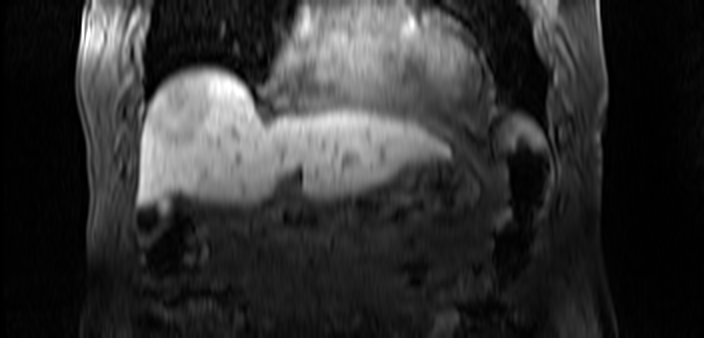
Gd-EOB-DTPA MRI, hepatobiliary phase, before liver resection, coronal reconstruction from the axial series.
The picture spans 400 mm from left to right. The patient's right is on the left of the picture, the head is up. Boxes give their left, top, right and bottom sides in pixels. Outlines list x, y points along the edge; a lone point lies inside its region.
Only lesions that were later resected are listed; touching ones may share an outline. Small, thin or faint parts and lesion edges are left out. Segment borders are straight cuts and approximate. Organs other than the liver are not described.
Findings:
- S2: outline (385, 116) (404, 116) (406, 121) (416, 121) (419, 127) (424, 127) (431, 137) (438, 137) (441, 143) (445, 143) (445, 146) (363, 147) (362, 143) (370, 143) (373, 137) (384, 137) (386, 135) (384, 130)
- S3: outline (361, 147) (446, 147) (451, 157) (417, 157) (414, 163) (405, 163) (380, 184) (355, 189) (353, 194) (335, 194) (332, 200) (313, 200) (306, 194) (302, 188) (305, 174) (312, 174) (325, 164) (334, 164) (337, 158)
- S4: outline (187, 69) (230, 74) (260, 121) (378, 111) (385, 135) (312, 173) (295, 168) (250, 205) (221, 205) (186, 189) (145, 200) (156, 180) (140, 174) (166, 157) (166, 85)
- S8: outline (164, 85) (165, 157) (157, 157) (154, 168) (140, 168) (142, 138) (146, 130) (148, 112) (150, 107) (156, 104) (158, 96) (164, 93)
No resected lesion lies on this slice.